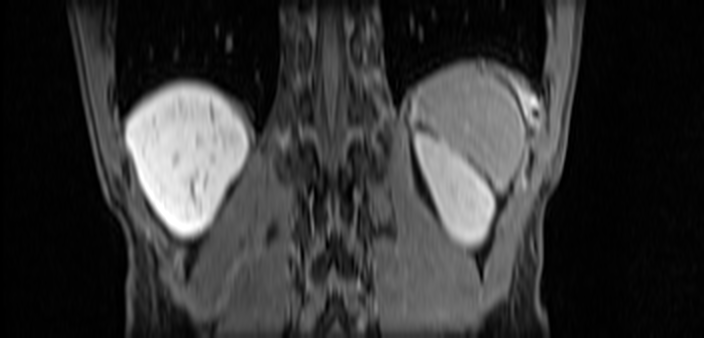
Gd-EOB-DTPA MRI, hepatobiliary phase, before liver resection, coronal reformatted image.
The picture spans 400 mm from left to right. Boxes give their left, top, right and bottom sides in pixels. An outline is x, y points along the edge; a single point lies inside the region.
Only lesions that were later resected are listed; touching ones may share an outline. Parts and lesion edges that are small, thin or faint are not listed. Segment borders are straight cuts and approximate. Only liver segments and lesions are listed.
{"segment 6": "left=126, top=121, right=247, bottom=231", "segment 7": "left=130, top=85, right=239, bottom=120"}
No lesion that was later resected is cut by this slice.